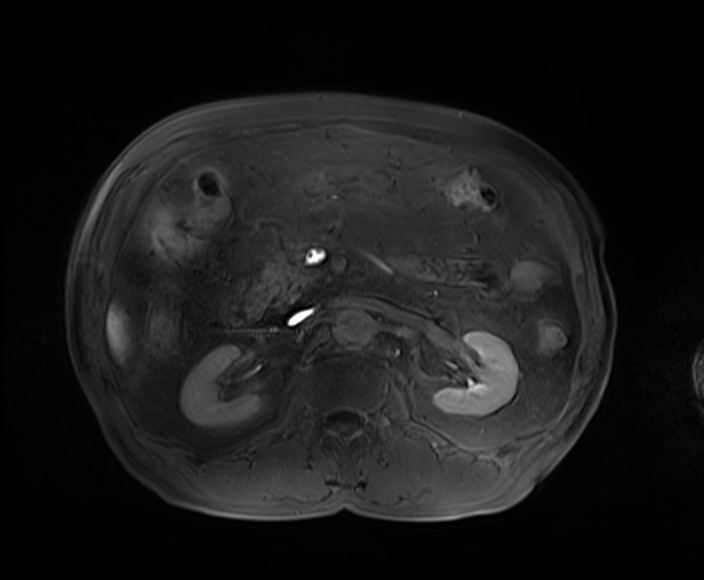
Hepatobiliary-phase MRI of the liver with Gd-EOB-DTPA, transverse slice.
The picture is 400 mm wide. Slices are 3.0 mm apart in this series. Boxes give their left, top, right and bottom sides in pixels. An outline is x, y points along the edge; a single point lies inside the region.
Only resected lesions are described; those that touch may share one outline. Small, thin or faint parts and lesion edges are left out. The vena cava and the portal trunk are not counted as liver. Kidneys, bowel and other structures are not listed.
Liver: left=106, top=306, right=125, bottom=349. Right paraspinal muscle group: left=198, top=442, right=339, bottom=503. The left paraspinal muscle group lies at left=358, top=436, right=499, bottom=505.
No resected lesion lies on this slice.